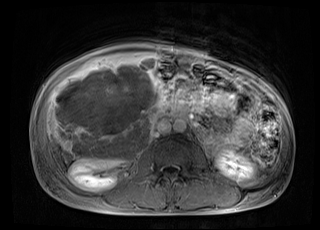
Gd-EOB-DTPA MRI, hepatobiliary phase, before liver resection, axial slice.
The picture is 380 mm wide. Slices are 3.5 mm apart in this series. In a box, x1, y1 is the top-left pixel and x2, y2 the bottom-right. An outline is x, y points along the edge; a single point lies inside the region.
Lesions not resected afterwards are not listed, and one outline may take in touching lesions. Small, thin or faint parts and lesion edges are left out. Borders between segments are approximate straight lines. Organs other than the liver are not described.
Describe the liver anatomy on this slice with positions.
Couinaud segment V lies at outline 132,52 156,55 154,74 156,79 161,84 164,106 167,112 165,116 160,117 51,103 52,98 60,84 90,60 114,54. Couinaud segment VI lies at outline 51,104 159,117 160,118 155,125 152,135 152,143 134,158 127,160 89,157 80,158 75,156 70,150 58,147 49,138 48,113. The focal liver lesion is seen at outline 151,57 155,65 146,72 157,99 144,149 127,160 80,158 66,149 57,132 55,99 68,79 82,80 102,66 115,74 121,64 138,66, located in Couinaud segments V and VI, longest diameter 152 mm here, darker than the surrounding parenchyma.